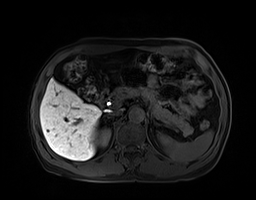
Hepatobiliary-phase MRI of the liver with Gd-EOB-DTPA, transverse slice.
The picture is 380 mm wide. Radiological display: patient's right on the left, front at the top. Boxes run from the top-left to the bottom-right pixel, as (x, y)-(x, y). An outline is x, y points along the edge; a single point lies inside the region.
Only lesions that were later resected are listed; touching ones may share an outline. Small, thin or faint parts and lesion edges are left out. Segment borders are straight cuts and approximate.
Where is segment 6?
Outline (92, 122) (95, 122) (91, 140) (94, 150) (93, 154) (84, 160) (71, 159) (57, 153) (49, 145) (43, 132) (43, 131).
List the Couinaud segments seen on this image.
Segments 5 and 6.
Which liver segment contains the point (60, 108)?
Segment 5.
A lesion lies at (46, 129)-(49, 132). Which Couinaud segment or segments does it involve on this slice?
Segment 6 with extension into segment 5.
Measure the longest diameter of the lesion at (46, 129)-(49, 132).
About 6 mm.
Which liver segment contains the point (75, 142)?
Segment 6.